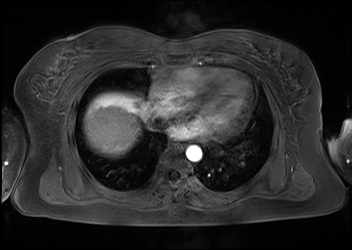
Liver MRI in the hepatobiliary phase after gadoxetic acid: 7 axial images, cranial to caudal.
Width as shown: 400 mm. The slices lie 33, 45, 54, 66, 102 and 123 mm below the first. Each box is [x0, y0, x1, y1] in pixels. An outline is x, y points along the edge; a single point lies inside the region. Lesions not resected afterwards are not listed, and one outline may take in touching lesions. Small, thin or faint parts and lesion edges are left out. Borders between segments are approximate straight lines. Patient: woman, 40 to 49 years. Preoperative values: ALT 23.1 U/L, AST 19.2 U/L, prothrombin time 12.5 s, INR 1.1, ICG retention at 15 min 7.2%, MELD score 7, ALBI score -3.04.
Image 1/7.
Cuts segments VII and VIII. Liver lesion at [86, 105, 140, 151], located in segment VII with extension into segment VIII, 64 mm across on this slice, hypointense to the surrounding liver.
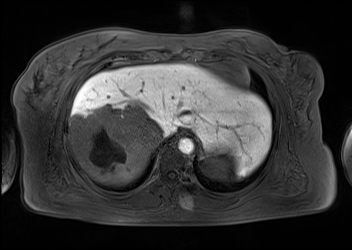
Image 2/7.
Cuts segments I, II, IV, VII and VIII. Liver lesion at [67, 103, 157, 181], lying in segment VII with extension into segment VIII, measuring 104 mm on this slice, hypointense to the surrounding liver.
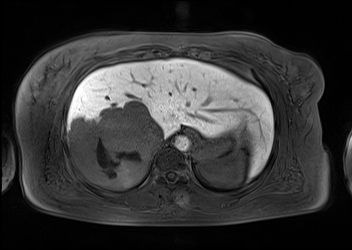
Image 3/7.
Cuts segments I, II, IV, VII and VIII. Liver lesion at [66, 101, 162, 188], in segment VII, partly also segment VIII, 109 mm across on this slice, darker than the surrounding parenchyma.
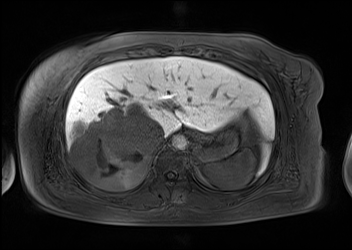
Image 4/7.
Cuts segments I, II, IV, VII and VIII. Liver lesion at [68, 104, 159, 190], located in segment VII, longest diameter 105 mm here, darker than the surrounding parenchyma.
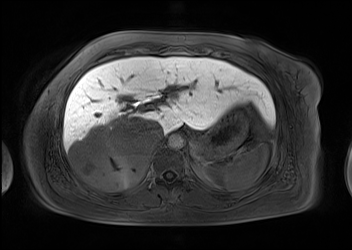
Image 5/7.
Cuts segments I, III, IV, V and VI. Liver lesion at [67, 116, 154, 190], lying in segment VI, 99 mm across on this slice, hypointense relative to the liver.
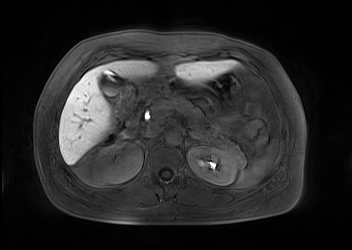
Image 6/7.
Cuts segments III, IV, V and VI. Liver lesion at outline 98,141 103,142 104,145 101,146 94,153 91,161 92,171 98,182 95,183 91,180 87,180 82,177 77,170 77,163 79,159, located in segment VI, 49 mm across on this slice, hypointense to the surrounding liver.
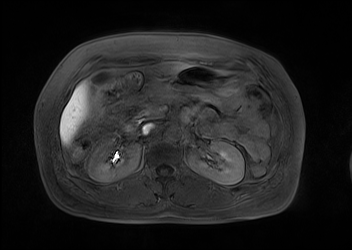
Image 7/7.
Cuts the liver.
Overall: liver lesion in segment VII, extending into segment VI, up to 110 mm across; later resected. Histology of the resected specimen: hepatic hemangioma.
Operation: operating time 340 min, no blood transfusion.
No post-hepatectomy liver failure of grade B or C was recorded.